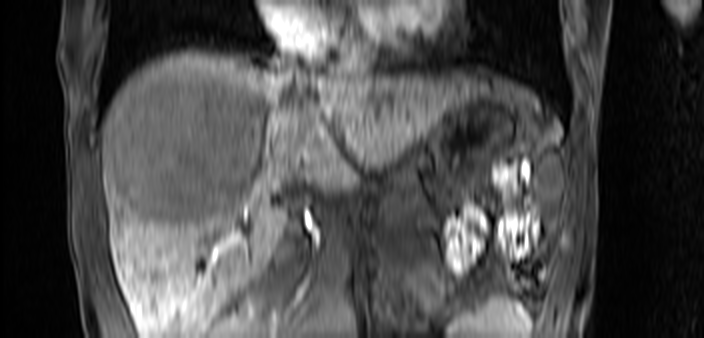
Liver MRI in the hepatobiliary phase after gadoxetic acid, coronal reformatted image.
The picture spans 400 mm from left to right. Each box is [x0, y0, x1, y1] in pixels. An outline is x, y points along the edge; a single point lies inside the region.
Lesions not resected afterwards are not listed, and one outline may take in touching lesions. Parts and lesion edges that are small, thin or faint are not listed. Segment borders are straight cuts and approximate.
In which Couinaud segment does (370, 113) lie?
S2.
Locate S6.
Outline 237,200 239,257 219,270 223,299 208,321 203,318 205,331 185,332 192,321 159,321 156,316 133,322 108,241 108,201.
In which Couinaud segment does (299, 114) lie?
S4.
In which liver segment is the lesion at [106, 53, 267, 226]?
S7, partly also S6.
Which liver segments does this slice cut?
S1, S2, S3, S4, S5, S6, S7 and S8.
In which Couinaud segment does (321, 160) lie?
S1.
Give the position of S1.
Outline 321,121 325,122 329,135 343,148 355,172 361,175 358,189 322,194 318,184 309,184 298,172 298,138 309,127 318,127.